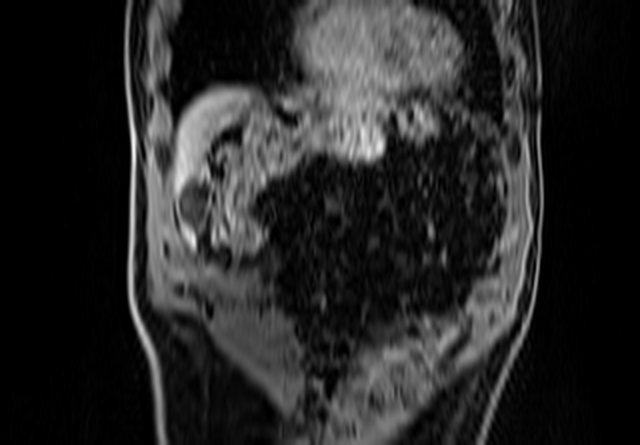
Preoperative liver MRI, hepatobiliary phase (gadoxetate), coronal reformat.
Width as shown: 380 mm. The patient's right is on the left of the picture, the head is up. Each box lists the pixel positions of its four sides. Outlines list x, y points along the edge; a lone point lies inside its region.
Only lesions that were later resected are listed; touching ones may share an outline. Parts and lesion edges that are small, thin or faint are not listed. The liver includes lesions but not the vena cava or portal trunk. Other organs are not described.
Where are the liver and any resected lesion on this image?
The liver lies at outline (207, 86) (246, 86) (257, 94) (245, 102) (245, 109) (235, 120) (223, 127) (217, 140) (209, 142) (211, 150) (207, 160) (201, 161) (188, 176) (181, 178) (185, 185) (175, 196) (178, 142) (171, 141) (170, 137) (180, 120) (176, 112) (184, 111) (186, 102).
No lesion that was later resected is cut by this slice.